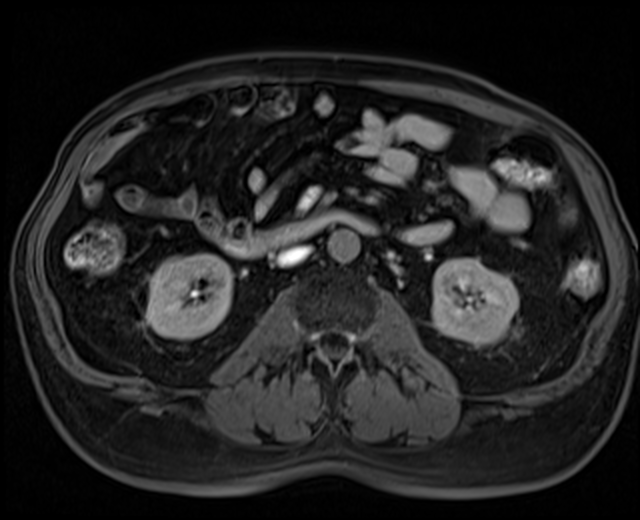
Gd-EOB-DTPA MRI, hepatobiliary phase, before liver resection, transverse slice.
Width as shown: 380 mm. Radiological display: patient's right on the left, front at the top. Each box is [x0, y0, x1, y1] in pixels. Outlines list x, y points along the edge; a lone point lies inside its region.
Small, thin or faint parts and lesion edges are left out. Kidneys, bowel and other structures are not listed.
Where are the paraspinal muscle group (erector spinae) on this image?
The right paraspinal muscle group (erector spinae) lies at outline 308,372 319,386 323,415 309,424 309,435 303,439 282,441 273,431 258,429 257,445 238,441 224,433 208,411 212,390 233,388 260,374 267,382. The left paraspinal muscle group (erector spinae) occupies outline 358,372 370,378 389,372 400,386 409,372 430,390 449,396 457,404 451,433 419,447 408,445 405,435 390,435 381,443 360,441 354,435 356,424 346,415 346,390.